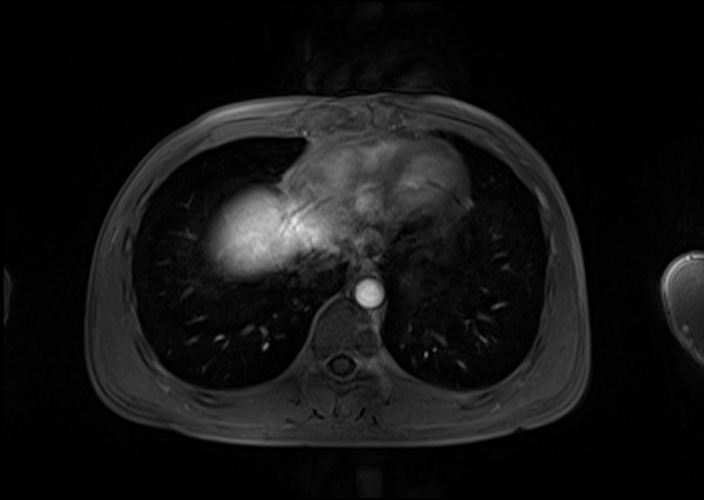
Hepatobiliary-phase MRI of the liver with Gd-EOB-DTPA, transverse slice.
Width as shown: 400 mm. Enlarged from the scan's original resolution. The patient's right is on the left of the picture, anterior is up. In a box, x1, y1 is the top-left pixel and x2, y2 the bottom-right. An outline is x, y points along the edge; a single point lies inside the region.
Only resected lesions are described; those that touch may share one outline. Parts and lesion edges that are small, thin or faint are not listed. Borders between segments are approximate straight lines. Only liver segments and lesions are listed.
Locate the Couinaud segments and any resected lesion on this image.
Couinaud segment II: x1=318 y1=220 x2=335 y2=249. Couinaud segment IV is seen at outline 248,190 277,192 315,216 319,222 317,245 307,251 288,251 274,243 269,235 228,205. Couinaud segment VIII occupies outline 226,206 239,212 244,220 254,228 259,228 274,244 285,248 289,253 283,261 265,269 235,275 214,267 210,246 206,240 214,220.
No lesion that was later resected is cut by this slice.